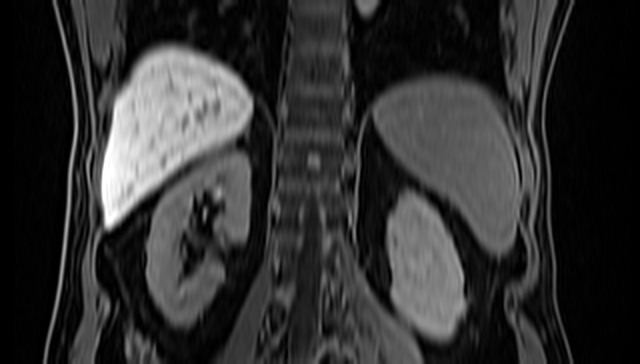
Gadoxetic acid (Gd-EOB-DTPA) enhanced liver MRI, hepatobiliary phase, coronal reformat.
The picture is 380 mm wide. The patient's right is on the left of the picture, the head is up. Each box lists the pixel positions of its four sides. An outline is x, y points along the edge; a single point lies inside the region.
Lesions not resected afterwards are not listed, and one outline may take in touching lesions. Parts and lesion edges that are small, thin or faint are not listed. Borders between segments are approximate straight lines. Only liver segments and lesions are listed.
Segment VI (right posterior section, inferior): outline (110, 126) (244, 126) (245, 130) (228, 146) (201, 151) (186, 166) (173, 171) (137, 203) (121, 226) (111, 226) (107, 232) (102, 221) (102, 168). Segment VII (right posterior section, superior) occupies outline (160, 46) (175, 46) (177, 51) (191, 51) (201, 61) (226, 66) (247, 92) (249, 125) (110, 125) (122, 87) (128, 84) (140, 62) (146, 61).